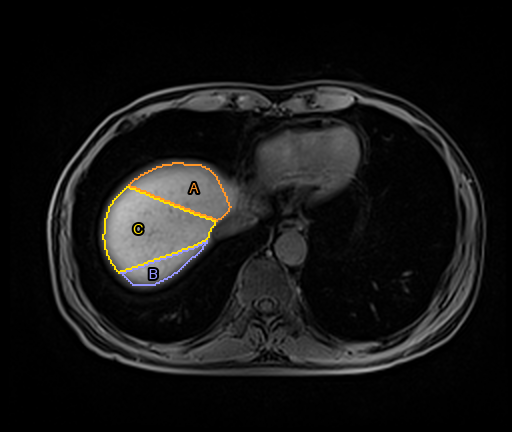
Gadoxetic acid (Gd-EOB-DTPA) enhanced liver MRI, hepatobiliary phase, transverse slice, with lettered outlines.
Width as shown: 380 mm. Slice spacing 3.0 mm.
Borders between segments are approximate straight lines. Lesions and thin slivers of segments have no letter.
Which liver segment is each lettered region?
A: segment IV
B: segment VII
C: segment VIII